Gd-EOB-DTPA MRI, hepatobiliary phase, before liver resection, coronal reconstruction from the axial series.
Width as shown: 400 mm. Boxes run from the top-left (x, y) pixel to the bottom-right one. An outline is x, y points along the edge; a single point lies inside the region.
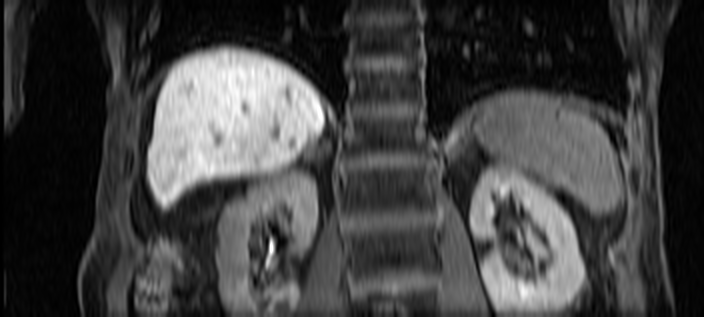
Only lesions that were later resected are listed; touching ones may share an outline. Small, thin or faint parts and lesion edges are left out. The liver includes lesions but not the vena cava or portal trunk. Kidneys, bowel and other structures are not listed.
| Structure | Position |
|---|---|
| liver | outline 206,48 247,48 249,53 264,53 276,63 286,63 315,91 323,125 295,157 278,168 263,168 260,173 227,173 224,179 199,179 177,194 168,205 161,205 148,178 148,154 154,135 156,107 174,64 189,53 204,53 |
| spleen | outline 495,95 544,95 567,111 586,116 603,133 613,159 619,186 613,204 606,210 591,210 546,173 483,147 474,130 476,112 |